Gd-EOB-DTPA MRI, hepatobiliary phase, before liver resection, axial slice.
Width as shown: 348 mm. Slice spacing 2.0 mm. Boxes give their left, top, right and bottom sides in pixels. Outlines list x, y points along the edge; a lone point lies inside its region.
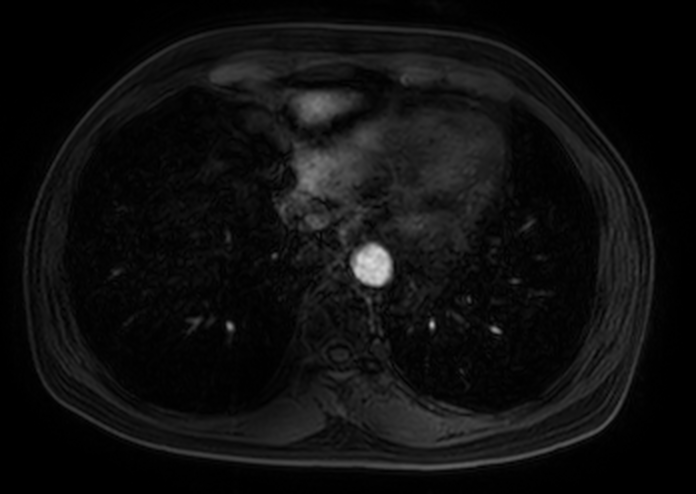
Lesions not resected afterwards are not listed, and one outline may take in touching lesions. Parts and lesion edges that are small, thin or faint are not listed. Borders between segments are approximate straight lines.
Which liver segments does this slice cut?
Couinaud segment II.